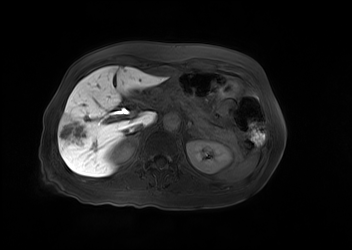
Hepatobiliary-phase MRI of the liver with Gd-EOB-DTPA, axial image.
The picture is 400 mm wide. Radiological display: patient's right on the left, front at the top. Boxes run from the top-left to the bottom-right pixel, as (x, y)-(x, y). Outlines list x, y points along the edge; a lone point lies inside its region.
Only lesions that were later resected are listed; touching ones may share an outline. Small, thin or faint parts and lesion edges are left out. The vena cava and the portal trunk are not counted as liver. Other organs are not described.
{"liver": "outline (106, 66) (131, 67) (146, 74) (168, 78) (159, 84) (127, 90) (120, 95) (119, 102) (98, 119) (102, 124) (108, 125) (132, 121) (144, 111) (156, 113) (156, 119) (148, 125) (129, 125) (121, 131) (122, 139) (108, 155) (114, 164) (111, 174) (83, 175) (72, 170) (61, 156) (58, 126) (67, 99) (77, 83)", "spleen": "outline (250, 158) (255, 158) (256, 159) (256, 162) (252, 166) (251, 170) (245, 174) (241, 178) (230, 179) (229, 176) (231, 175) (238, 167) (245, 163) (246, 161)", "right back muscle group (paraspinal)": "(132, 180)", "left back muscle group (paraspinal)": "(185, 183)", "hepatic lesion": "(59, 122)-(85, 140); longest diameter 31 mm here; hypointense to the surrounding liver"}